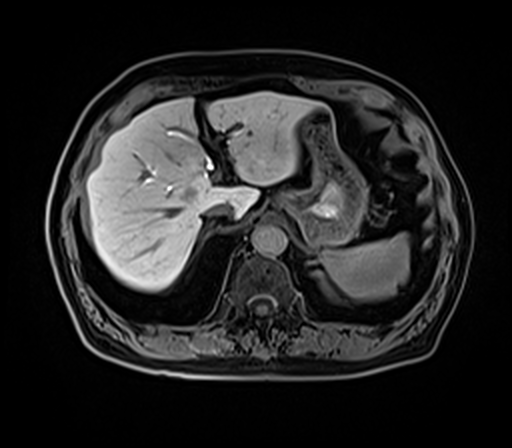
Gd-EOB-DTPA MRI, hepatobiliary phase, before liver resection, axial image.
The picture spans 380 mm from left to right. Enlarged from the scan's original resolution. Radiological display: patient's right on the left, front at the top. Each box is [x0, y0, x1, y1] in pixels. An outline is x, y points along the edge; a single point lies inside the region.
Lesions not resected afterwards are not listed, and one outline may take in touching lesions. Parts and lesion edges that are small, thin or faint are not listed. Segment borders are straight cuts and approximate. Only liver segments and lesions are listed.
S1 lies at outline 242,184 257,188 259,195 239,219 234,217 236,212 231,205 227,203 212,205 210,190 214,186 231,188. S3 occupies outline 256,92 297,96 319,104 300,117 293,126 293,139 297,148 293,171 283,179 265,185 252,185 240,177 236,169 236,160 230,153 230,130 216,129 208,117 208,106 212,102. S4: outline 180,98 193,100 193,119 197,126 195,137 205,154 201,171 211,186 209,195 136,119 158,104. S7 is seen at outline 156,210 203,210 199,214 201,225 179,273 161,289 140,289 114,275 100,257 92,235 92,212. S8: outline 134,120 137,120 203,188 211,200 211,205 207,209 90,211 88,180 102,161 102,150 110,136 127,128. The hepatic lesion is seen at outline 186,188 197,188 199,190 199,197 195,201 184,201 182,199 182,192, lying in S8, 14 mm across on this slice, hypointense to the surrounding liver.